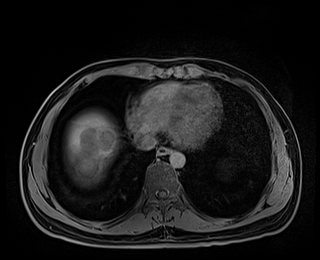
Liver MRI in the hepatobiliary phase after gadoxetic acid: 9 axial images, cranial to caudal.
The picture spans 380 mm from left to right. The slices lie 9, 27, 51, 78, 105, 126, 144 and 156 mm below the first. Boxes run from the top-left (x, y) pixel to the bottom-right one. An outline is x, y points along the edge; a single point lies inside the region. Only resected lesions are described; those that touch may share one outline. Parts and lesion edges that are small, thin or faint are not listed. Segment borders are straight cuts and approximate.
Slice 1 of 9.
Seen here: S4, S7 and S8. Focal liver lesion at (67, 127) to (115, 179), located in S8 with extension into S7, 67 mm across on this slice, hypointense relative to the liver.
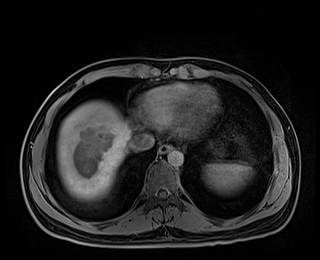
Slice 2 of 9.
Seen here: S4, S7 and S8. Focal liver lesion at (73, 126) to (115, 178), lying in S8 with extension into S7, measuring 65 mm on this slice, hypointense to the surrounding liver.
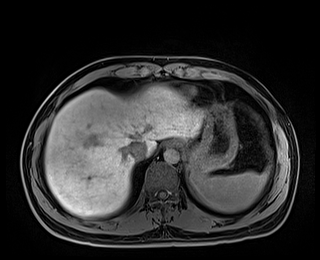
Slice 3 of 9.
Seen here: S1, S2, S4, S7 and S8. Focal liver lesion at (81, 131) to (108, 149), located in S8, longest diameter 36 mm here, darker than the surrounding parenchyma.
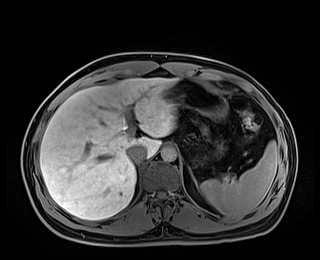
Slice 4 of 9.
Seen here: S1, S2, S4, S7 and S8.
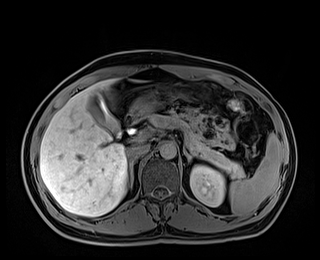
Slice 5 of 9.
Seen here: S4, S5 and S6.
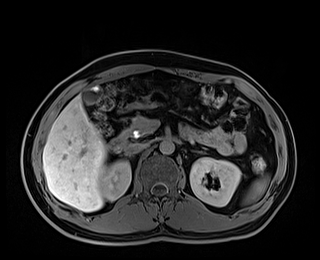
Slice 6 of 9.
Seen here: S5 and S6.
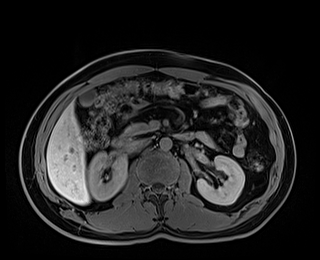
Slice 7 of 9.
Seen here: S5 and S6.
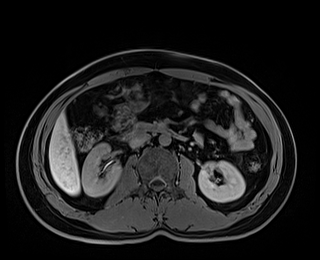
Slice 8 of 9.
Seen here: the liver.
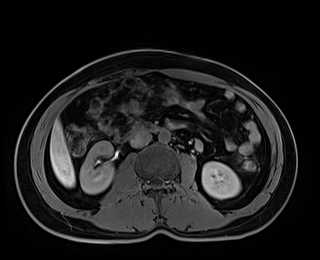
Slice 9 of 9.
Seen here: the liver.
Overall: focal liver lesion in S8 with extension into S7, up to 68 mm across; later resected. Pathology after resection: hepatocellular carcinoma. Non-tumoral liver on pathology: fibrosis or cirrhosis.